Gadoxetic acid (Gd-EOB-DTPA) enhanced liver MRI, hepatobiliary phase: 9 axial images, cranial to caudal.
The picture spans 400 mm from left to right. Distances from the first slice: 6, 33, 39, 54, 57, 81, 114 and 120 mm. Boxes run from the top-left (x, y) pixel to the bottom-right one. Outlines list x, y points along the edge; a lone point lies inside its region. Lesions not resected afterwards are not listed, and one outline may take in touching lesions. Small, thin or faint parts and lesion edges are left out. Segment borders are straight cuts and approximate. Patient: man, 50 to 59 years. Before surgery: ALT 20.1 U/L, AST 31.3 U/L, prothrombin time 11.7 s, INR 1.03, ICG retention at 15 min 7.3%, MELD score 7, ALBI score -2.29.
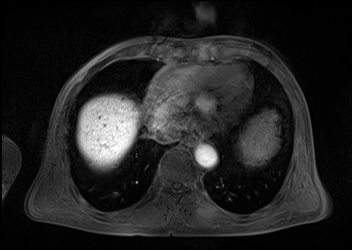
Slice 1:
Cuts Couinaud segments IV, VII and VIII.
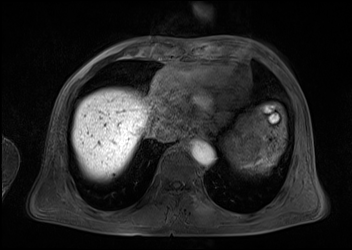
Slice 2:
Cuts Couinaud segments IV, VII and VIII.
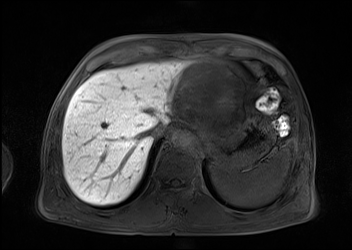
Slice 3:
Cuts Couinaud segments I, II, IV, VII and VIII. Lesion at (172, 58) to (244, 130), located in Couinaud segment II, measuring 93 mm on this slice, darker than the surrounding parenchyma.
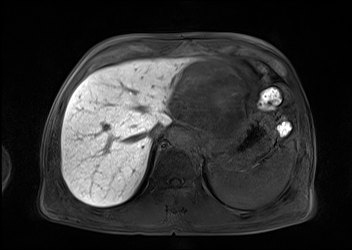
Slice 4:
Cuts Couinaud segments I, II, IV, VII and VIII. Lesion at (166, 57) to (250, 133), in Couinaud segment II, 100 mm across on this slice, darker than the surrounding parenchyma.
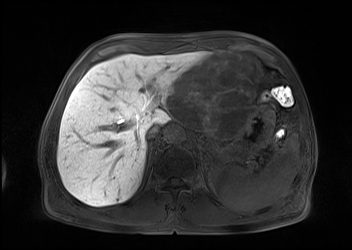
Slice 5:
Cuts Couinaud segments I, II, IV, VII and VIII. Lesion at (163, 51) to (253, 139), in Couinaud segment II, longest diameter 111 mm here, darker than the surrounding parenchyma.
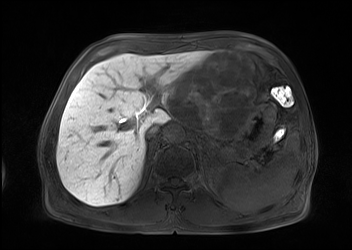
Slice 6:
Cuts Couinaud segments I, II, IV, VII and VIII. Lesion at (163, 50) to (255, 138), lying in Couinaud segment II, 112 mm across on this slice, hypointense to the surrounding liver.
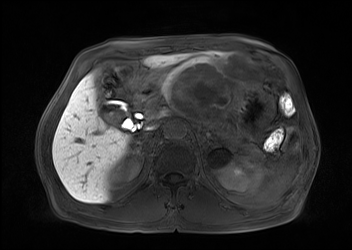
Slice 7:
Cuts Couinaud segments III, IV, V and VI. Lesion at (166, 51) to (262, 122), lying in Couinaud segment III, 114 mm across on this slice, hypointense to the surrounding liver.
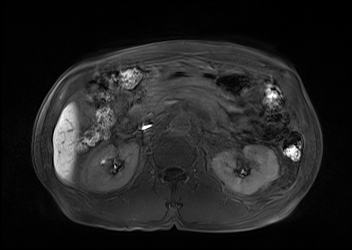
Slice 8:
Cuts the liver.
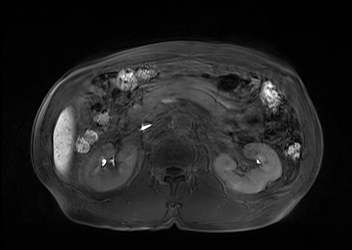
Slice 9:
Cuts the liver.
Overall: lesion in Couinaud segments II and III, up to 121 mm across; later resected. Histology of the resected specimen: hepatocellular carcinoma.
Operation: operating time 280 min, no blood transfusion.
No post-hepatectomy liver failure of grade B or C was recorded.